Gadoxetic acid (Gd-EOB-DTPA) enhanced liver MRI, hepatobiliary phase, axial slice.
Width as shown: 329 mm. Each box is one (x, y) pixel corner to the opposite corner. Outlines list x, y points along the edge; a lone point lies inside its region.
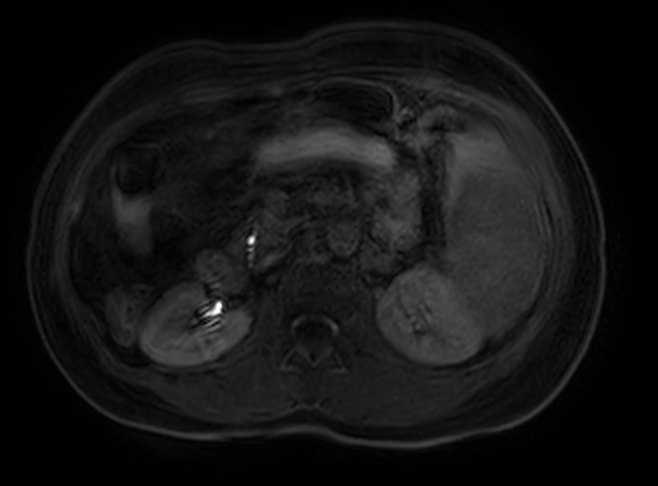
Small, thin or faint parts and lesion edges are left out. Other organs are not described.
The spleen is seen at outline 474,138 491,142 529,186 541,236 541,263 535,281 523,305 501,325 482,319 452,267 452,174 464,144.